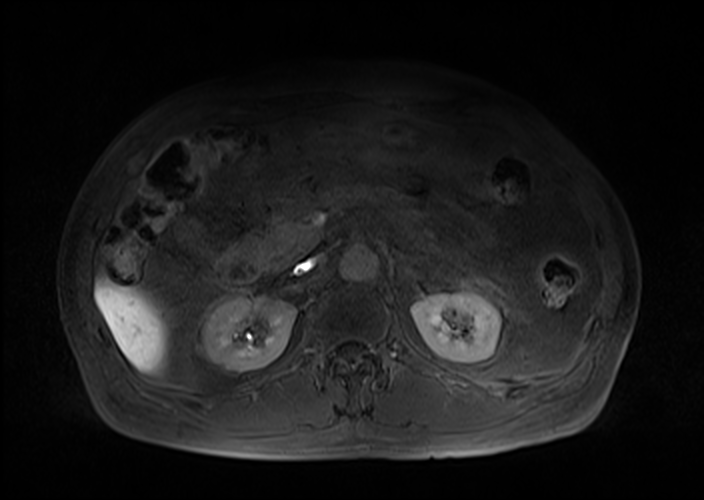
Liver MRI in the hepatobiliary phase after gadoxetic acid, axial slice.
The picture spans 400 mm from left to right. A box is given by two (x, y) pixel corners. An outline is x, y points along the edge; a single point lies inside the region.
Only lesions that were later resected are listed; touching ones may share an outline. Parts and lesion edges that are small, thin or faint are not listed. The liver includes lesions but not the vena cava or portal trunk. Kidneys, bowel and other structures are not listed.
The liver is seen at (96, 278)-(165, 375). Right paraspinal musculature: (206, 372)-(343, 433). Left paraspinal musculature: (358, 372)-(501, 431).
No lesion that was later resected is cut by this slice.